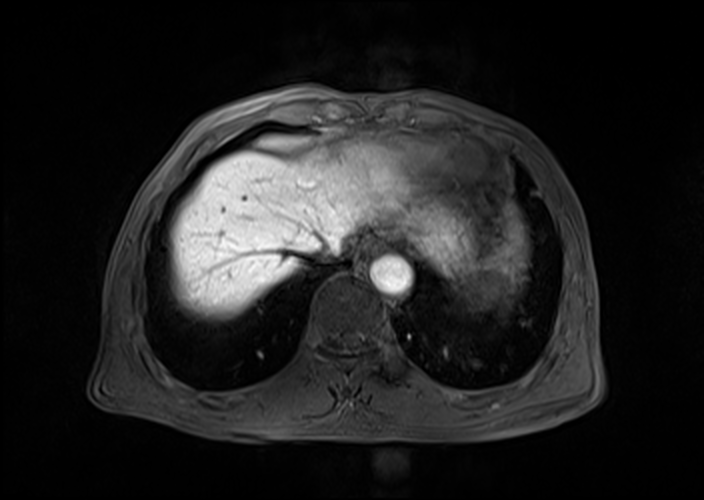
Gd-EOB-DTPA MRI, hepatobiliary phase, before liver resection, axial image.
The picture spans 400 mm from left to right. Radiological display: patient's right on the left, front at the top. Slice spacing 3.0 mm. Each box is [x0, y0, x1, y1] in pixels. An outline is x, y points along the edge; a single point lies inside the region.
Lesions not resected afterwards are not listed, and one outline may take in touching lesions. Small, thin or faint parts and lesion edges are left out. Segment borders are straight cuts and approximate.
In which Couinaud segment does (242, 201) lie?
Segment 8.
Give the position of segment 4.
Outline 324,146 331,148 333,209 337,222 337,239 325,243 270,157 293,158.
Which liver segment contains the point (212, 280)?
Segment 7.
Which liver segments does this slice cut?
Segments 2, 4, 7 and 8.
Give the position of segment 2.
Outline 332,148 363,148 387,174 387,199 383,209 356,225 347,239 338,239.